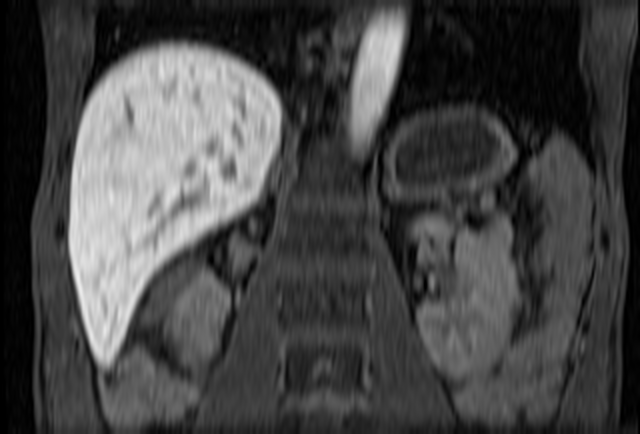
Liver MRI in the hepatobiliary phase after gadoxetic acid, coronal reformat.
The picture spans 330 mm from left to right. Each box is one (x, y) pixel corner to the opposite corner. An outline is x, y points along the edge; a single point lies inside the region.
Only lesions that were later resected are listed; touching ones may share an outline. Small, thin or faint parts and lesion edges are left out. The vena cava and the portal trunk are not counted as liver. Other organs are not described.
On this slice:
- Liver: outline 157,41 208,41 258,68 281,103 279,147 257,201 223,216 206,236 195,238 192,250 177,250 158,264 113,364 95,365 66,242 74,144 100,76 113,61
- Spleen: outline 553,129 577,150 587,184 587,222 575,225 570,243 546,235 544,225 554,222 552,205 532,174 532,157 546,154